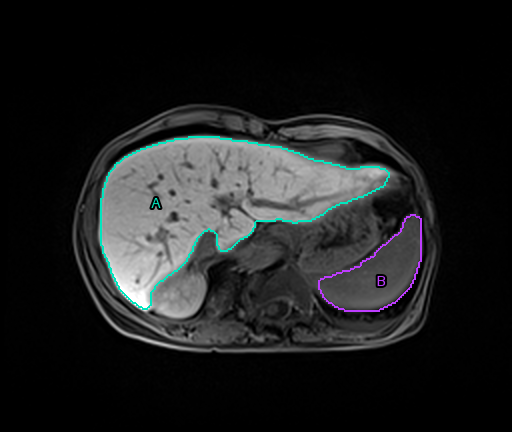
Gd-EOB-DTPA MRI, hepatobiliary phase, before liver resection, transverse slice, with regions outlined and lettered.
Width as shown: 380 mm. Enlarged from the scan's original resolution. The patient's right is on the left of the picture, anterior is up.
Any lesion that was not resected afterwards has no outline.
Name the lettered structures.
A: liver
B: spleen